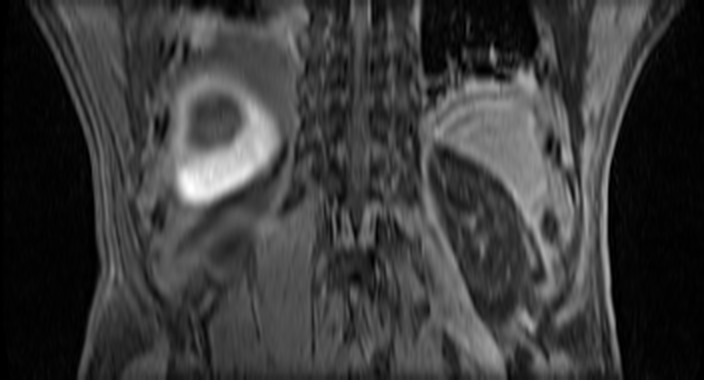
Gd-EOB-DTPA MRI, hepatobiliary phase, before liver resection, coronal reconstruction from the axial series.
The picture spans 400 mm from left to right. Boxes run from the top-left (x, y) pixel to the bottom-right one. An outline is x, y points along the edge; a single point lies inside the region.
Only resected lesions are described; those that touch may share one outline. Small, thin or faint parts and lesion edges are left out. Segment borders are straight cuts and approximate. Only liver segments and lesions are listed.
Segment VI lies at outline 172,153 265,153 265,156 240,184 223,189 212,200 198,200 196,205 187,205 176,188 182,178 180,173 174,172 178,164 168,162. Segment VII occupies outline 193,74 226,74 253,91 251,98 261,101 261,114 275,133 268,152 170,151 176,122 184,120 174,114 174,96 192,83. The liver lesion is seen at outline 197,90 228,90 245,106 243,114 251,117 237,133 234,147 213,149 220,157 195,157 180,141 186,135 180,122 190,114 184,109 186,96, lying in segment VII, 43 mm across on this slice, hypointense to the surrounding liver.